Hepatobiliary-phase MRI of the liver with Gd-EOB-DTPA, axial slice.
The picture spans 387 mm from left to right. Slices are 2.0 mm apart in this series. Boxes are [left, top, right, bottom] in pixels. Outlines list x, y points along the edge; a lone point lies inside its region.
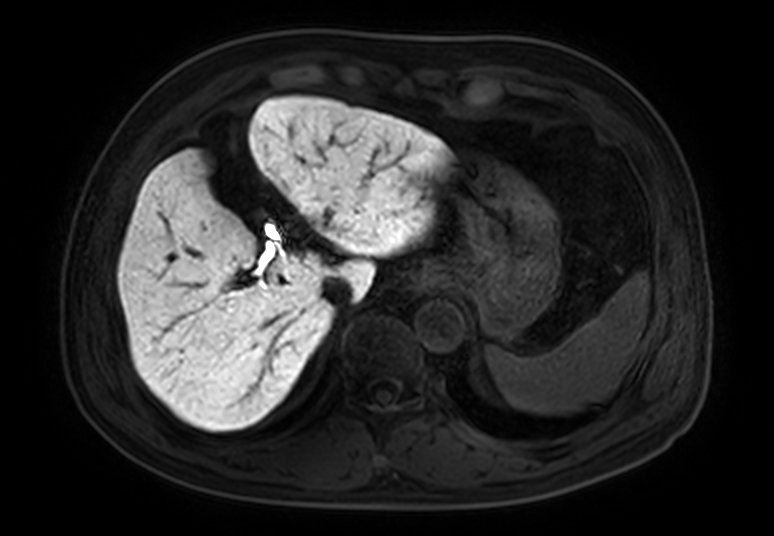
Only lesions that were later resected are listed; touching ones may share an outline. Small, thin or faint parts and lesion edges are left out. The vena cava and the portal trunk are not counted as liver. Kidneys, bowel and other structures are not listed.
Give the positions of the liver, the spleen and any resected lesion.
The liver occupies outline 276,92 409,118 453,157 423,172 429,223 365,260 375,277 359,299 341,277 317,276 329,321 279,399 237,425 192,421 142,381 120,295 130,222 152,176 182,154 207,154 207,189 259,242 257,261 239,274 244,286 267,282 292,258 360,259 260,171 250,120. The spleen is seen at outline 638,272 647,276 645,321 611,389 571,411 534,411 512,405 500,393 484,359 488,346 499,346 516,358 545,358 593,322 618,288.
No lesion that was later resected is cut by this slice.